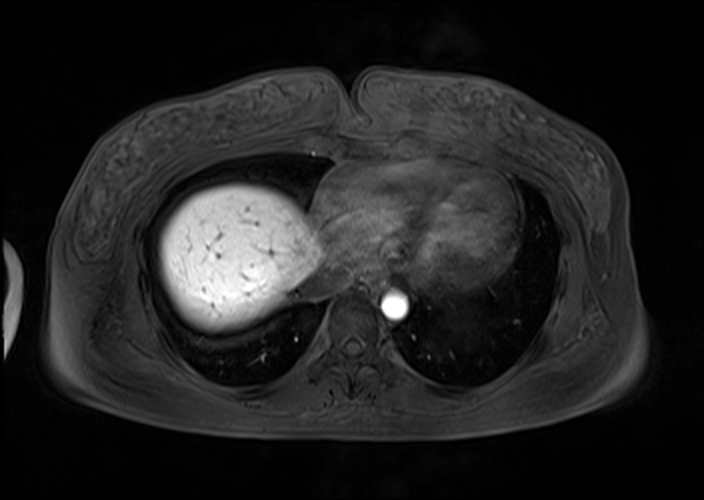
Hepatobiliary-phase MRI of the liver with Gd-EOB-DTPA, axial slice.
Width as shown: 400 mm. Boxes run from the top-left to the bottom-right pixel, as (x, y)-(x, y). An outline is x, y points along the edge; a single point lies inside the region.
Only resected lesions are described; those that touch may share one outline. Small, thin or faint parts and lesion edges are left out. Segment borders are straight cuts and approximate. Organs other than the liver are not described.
S4 lies at (277, 216). S7 is seen at (219, 315). S8 is seen at (208, 251).
No resected lesion lies on this slice.